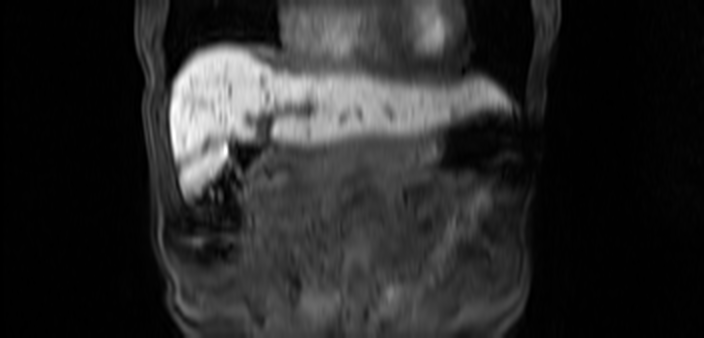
Hepatobiliary-phase MRI of the liver with Gd-EOB-DTPA, coronal reformat.
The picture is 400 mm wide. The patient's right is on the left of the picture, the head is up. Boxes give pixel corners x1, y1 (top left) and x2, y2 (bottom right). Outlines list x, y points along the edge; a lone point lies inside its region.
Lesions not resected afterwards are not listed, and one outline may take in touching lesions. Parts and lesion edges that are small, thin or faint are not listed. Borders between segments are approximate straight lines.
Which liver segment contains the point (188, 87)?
Segment 8.
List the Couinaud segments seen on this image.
Segments 2, 3, 4, 5 and 8.